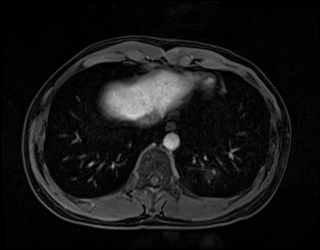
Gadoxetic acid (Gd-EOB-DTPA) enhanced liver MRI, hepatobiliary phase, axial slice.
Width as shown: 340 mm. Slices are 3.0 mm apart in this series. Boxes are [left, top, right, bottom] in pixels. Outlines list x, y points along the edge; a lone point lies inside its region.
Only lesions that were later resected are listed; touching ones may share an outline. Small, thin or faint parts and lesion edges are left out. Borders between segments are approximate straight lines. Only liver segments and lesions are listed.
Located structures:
- Segment II: (169, 88)
- Segment IV: (141, 95)
- Segment VIII: (115, 104)